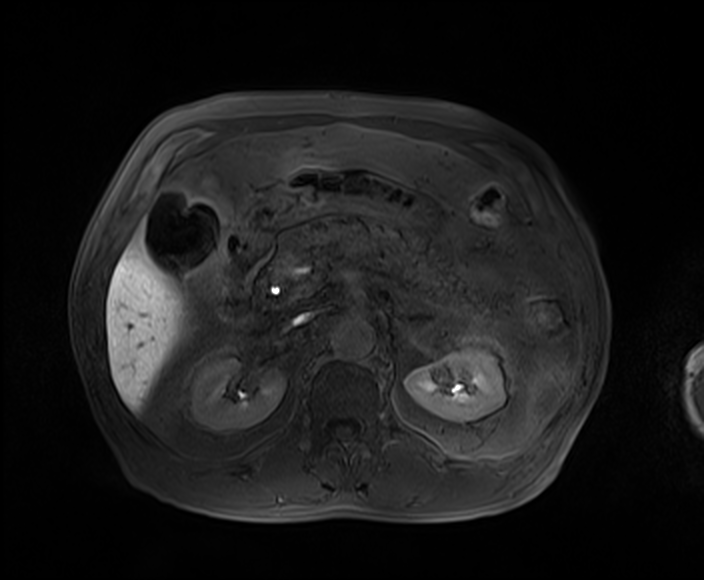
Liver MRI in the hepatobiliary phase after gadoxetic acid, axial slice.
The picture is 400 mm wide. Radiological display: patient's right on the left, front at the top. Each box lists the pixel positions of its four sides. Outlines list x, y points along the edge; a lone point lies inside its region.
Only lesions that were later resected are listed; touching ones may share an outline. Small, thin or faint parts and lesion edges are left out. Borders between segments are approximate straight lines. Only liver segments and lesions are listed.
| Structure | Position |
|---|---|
| segment V | left=108, top=230, right=189, bottom=337 |
| segment VI | left=108, top=336, right=185, bottom=409 |
No resected lesion lies on this slice.